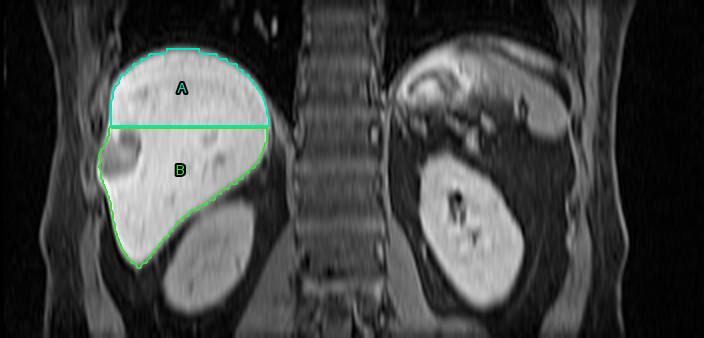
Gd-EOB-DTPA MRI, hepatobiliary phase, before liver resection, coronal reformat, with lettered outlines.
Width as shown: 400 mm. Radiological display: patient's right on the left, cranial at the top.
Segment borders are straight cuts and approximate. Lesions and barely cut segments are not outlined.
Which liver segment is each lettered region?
A: segment VII
B: segment VI